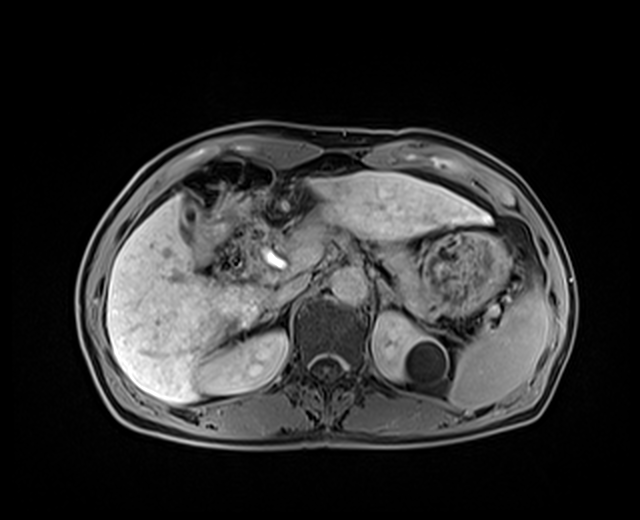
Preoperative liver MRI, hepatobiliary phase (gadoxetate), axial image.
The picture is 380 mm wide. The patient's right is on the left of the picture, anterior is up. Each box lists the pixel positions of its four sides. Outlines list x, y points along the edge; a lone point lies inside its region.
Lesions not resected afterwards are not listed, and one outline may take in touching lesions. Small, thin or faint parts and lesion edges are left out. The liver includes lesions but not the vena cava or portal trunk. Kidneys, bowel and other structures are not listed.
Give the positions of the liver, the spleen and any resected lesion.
The liver is seen at outline (176, 194) (181, 194) (179, 231) (193, 254) (191, 261) (195, 275) (204, 282) (236, 288) (253, 286) (259, 292) (257, 303) (244, 307) (225, 322) (219, 337) (213, 340) (211, 349) (197, 364) (191, 385) (197, 390) (199, 399) (193, 403) (168, 403) (146, 395) (114, 361) (106, 333) (106, 290) (112, 264) (120, 248) (156, 208) and outline (362, 170) (403, 172) (424, 182) (445, 186) (471, 198) (482, 210) (489, 212) (493, 216) (493, 225) (450, 225) (409, 239) (364, 241) (342, 227) (304, 179) (331, 178). The spleen is seen at outline (532, 294) (541, 302) (541, 335) (531, 367) (509, 389) (479, 405) (464, 407) (454, 401) (454, 380) (458, 379) (462, 358) (472, 348) (495, 336) (506, 325) (510, 312).
No resected lesion lies on this slice.